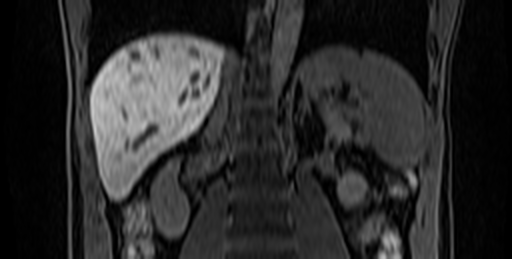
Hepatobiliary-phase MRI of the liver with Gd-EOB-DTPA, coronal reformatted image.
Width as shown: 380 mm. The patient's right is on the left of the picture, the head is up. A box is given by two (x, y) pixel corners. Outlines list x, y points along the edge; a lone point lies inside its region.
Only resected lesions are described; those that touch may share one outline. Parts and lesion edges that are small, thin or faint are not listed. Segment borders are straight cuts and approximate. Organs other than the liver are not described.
Couinaud segment VI is seen at (90, 93)-(215, 197). Couinaud segment VII: (92, 32)-(221, 92). The focal liver lesion lies at (126, 45)-(139, 60), in Couinaud segment VII, measuring 14 mm on this slice, hypointense relative to the liver.